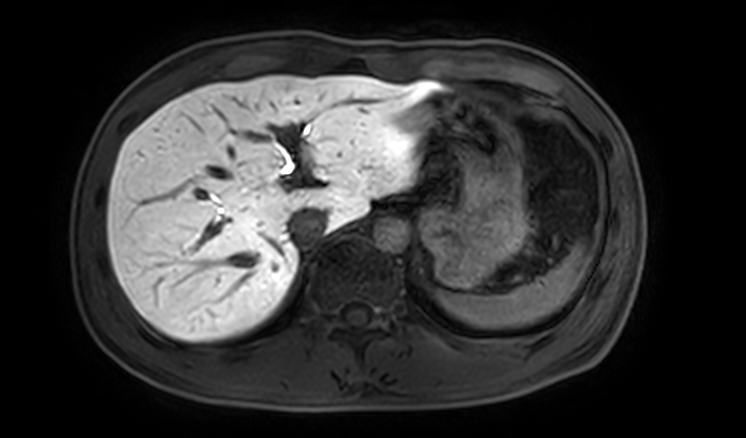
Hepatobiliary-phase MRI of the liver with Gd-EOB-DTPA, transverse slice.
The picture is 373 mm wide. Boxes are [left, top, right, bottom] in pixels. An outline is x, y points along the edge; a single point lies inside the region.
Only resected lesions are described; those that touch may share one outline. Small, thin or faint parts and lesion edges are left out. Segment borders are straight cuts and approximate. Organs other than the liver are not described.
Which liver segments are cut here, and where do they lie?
Segment 1 occupies outline 324,184 349,186 369,196 373,200 369,215 353,223 344,223 324,237 326,226 330,223 328,214 317,207 296,209 290,199 294,190. Segment 3 is seen at [296, 74, 453, 201]. Segment 4 is seen at outline 266,78 295,78 299,123 286,125 277,132 277,143 287,152 281,183 291,192 291,201 162,109 176,98 210,84. Segment 7 occupies outline 294,248 299,257 289,293 267,321 235,333 176,341 140,315 120,283 124,276. Segment 8 occupies outline 158,110 285,196 297,210 289,220 289,237 297,247 120,277 110,241 110,190 128,136.
No resected lesion lies on this slice.